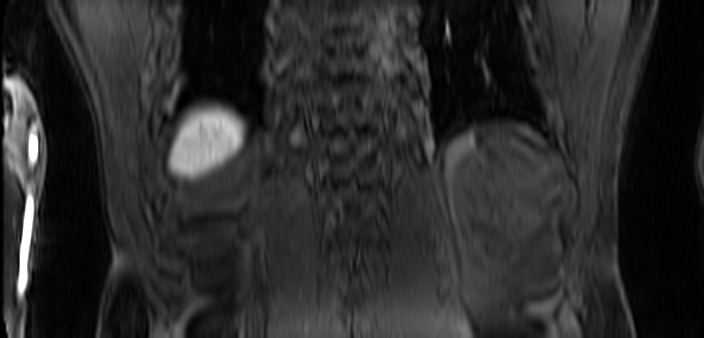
Hepatobiliary-phase MRI of the liver with Gd-EOB-DTPA, coronal reconstruction from the axial series.
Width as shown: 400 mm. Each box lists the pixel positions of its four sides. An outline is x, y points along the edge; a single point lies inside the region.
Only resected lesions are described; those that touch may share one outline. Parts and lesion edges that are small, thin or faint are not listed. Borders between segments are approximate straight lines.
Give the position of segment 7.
Outline (203, 111) (226, 111) (237, 122) (239, 131) (182, 131) (187, 121) (200, 116).
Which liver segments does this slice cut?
Segments 6 and 7.
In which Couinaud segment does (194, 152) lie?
Segment 6.
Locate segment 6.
Outline (181, 132) (239, 132) (239, 146) (202, 173) (177, 173) (170, 159).